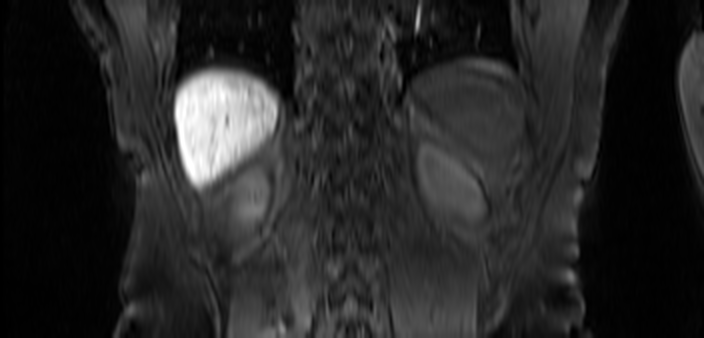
Gadoxetic acid (Gd-EOB-DTPA) enhanced liver MRI, hepatobiliary phase, coronal reformat.
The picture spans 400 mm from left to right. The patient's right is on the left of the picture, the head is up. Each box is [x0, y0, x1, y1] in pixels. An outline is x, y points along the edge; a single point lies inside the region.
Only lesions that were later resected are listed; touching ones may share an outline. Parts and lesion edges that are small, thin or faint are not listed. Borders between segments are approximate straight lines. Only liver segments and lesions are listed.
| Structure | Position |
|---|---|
| segment VI | outline 178,127 273,127 273,130 250,152 223,168 208,184 193,184 184,167 |
| segment VII | outline 195,74 250,74 253,79 260,79 275,96 275,125 177,126 176,96 182,85 |
This slice passes through no resected lesion.